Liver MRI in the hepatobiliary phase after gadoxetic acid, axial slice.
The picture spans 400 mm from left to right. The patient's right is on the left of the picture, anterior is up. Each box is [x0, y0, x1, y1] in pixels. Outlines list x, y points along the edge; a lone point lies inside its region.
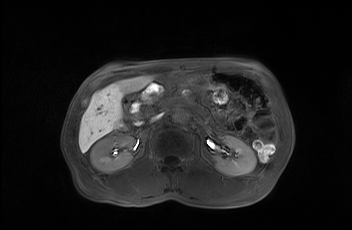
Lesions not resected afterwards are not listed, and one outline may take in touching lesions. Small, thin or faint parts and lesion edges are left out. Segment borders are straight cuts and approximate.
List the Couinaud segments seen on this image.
S4, S5 and S6.
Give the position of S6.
Outline 81,119 85,119 115,127 111,131 96,140 85,152 82,152 79,147 79,125 81,122.
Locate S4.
[115, 76, 152, 95].
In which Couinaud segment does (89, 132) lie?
S6.